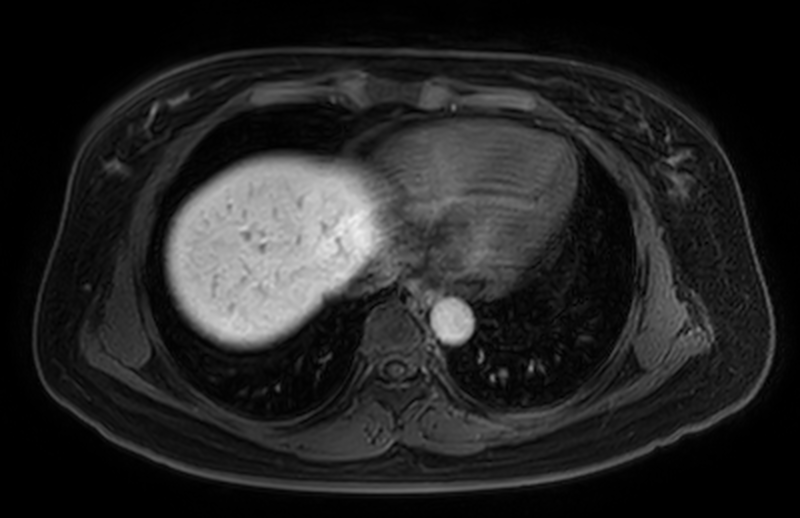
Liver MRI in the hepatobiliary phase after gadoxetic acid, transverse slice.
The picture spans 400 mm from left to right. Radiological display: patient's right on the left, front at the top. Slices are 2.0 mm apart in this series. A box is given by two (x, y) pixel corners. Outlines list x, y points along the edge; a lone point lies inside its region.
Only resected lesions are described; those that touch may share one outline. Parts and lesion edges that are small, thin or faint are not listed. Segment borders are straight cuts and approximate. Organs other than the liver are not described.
Couinaud segment IV lies at (325, 207). Couinaud segment VII: (256, 325). Couinaud segment VIII lies at (220, 259).
No lesion that was later resected is cut by this slice.